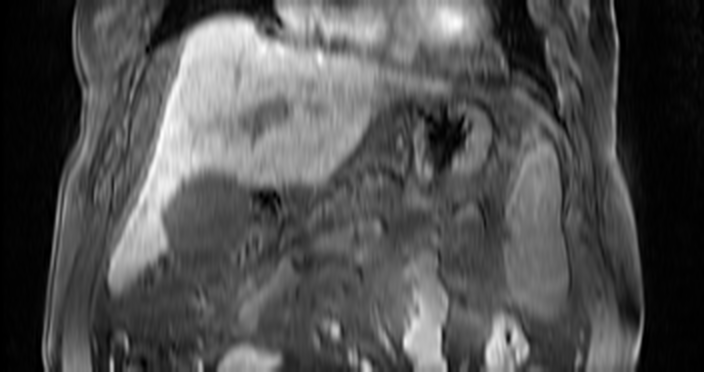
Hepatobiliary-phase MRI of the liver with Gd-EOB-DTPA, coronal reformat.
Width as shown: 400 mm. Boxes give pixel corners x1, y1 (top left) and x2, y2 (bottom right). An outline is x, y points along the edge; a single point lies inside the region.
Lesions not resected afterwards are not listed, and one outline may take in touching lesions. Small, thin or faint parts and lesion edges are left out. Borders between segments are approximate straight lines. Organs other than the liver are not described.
Anatomy and findings:
- Segment 2: outline 310,52 352,52 355,58 376,58 383,70 442,76 449,82 449,91 399,92 377,111 374,121 262,121 262,111 276,94 296,85
- Segment 3: outline 260,122 371,122 371,126 363,129 363,138 355,146 351,161 341,162 333,170 332,179 321,179 318,185 257,185 254,179 246,179 244,164 252,155 254,134 258,132
- Segment 4: outline 218,12 242,12 265,41 309,47 295,85 275,94 261,121 243,123 253,134 245,179 202,173 184,156 161,156 158,149 174,77 200,56 194,47 204,45
- Segment 5: outline 157,145 161,157 184,157 201,173 189,173 177,196 161,210 167,245 163,254 143,261 140,272 111,290 108,274 116,245 148,178 146,170 152,167
- Segment 8: outline 211,12 217,12 217,15 209,18 203,45 193,47 199,56 195,57 192,63 181,63 190,30 196,29
This slice passes through no resected lesion.